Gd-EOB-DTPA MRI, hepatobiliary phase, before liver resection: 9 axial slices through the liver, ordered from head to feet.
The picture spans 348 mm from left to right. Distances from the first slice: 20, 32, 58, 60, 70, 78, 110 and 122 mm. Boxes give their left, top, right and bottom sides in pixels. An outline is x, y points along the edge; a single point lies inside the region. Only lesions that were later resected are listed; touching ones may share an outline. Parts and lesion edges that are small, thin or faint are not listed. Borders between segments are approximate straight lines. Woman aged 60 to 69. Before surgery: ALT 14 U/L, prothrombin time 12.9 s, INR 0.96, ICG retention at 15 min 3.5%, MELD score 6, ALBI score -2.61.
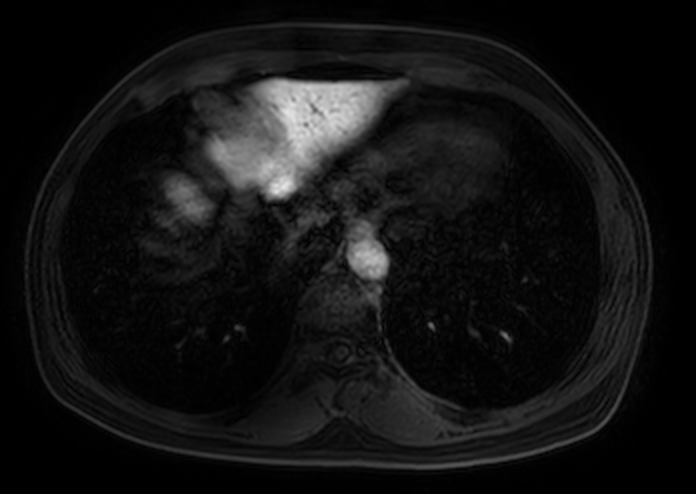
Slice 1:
Cuts Couinaud segments II, IV and VIII.
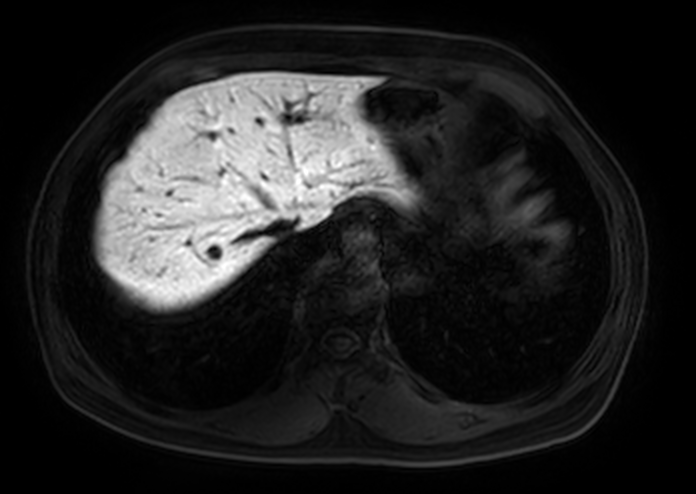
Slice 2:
Cuts Couinaud segments I, II, IV, VII and VIII.
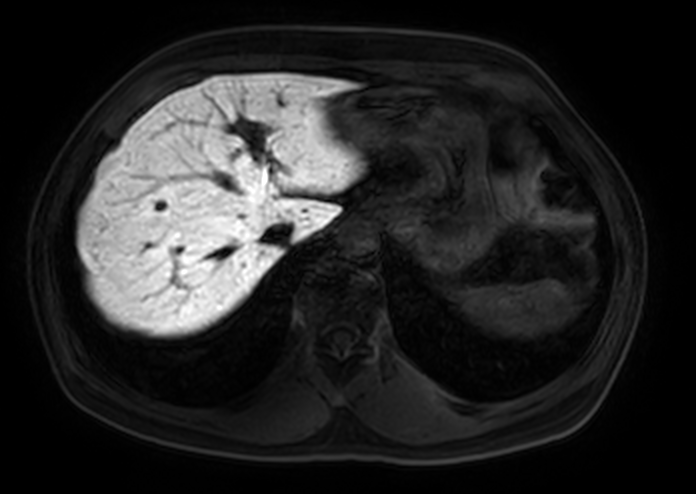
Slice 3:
Cuts Couinaud segments I, II, IV, VII and VIII.
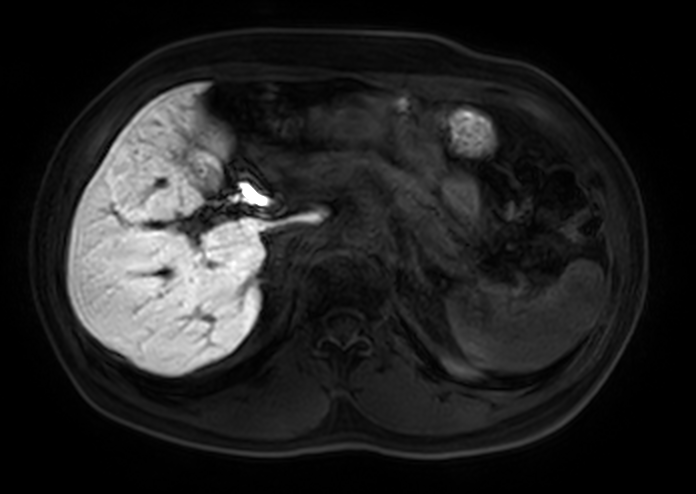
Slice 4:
Cuts Couinaud segments I, IV, V and VI. Lesion at left=104, top=142, right=135, bottom=187, located in Couinaud segment V, 24 mm across on this slice.
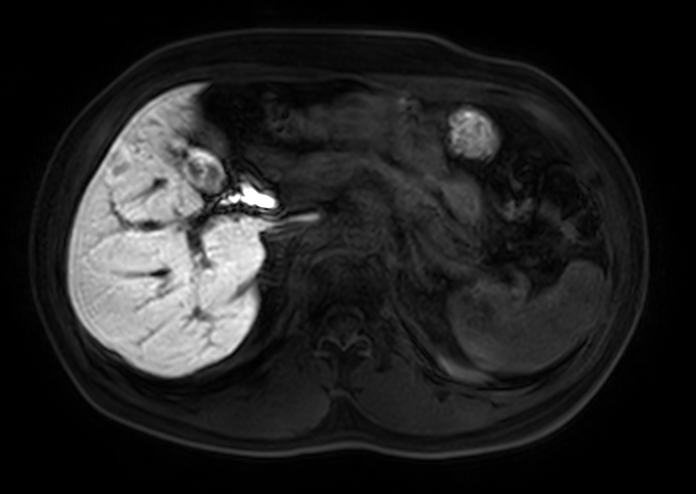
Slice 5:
Cuts Couinaud segments I, IV, V and VI. Lesion at left=100, top=140, right=135, bottom=185, in Couinaud segment V, longest diameter 24 mm here.
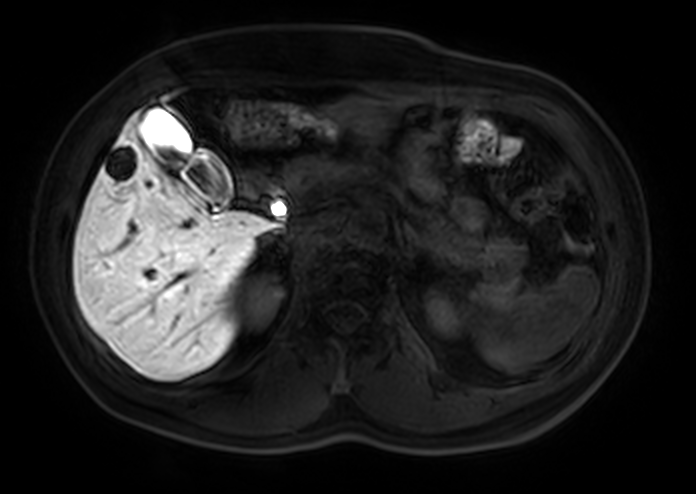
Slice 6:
Cuts Couinaud segments V and VI. Lesion at left=104, top=140, right=143, bottom=187, lying in Couinaud segment V, longest diameter 24 mm here, darker than the surrounding parenchyma.
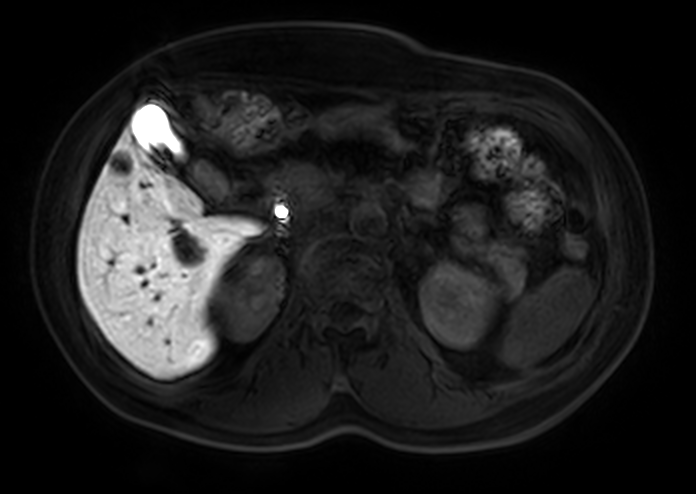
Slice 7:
Cuts Couinaud segments V and VI. Lesion at left=106, top=144, right=139, bottom=181, in Couinaud segment V, 20 mm across on this slice.
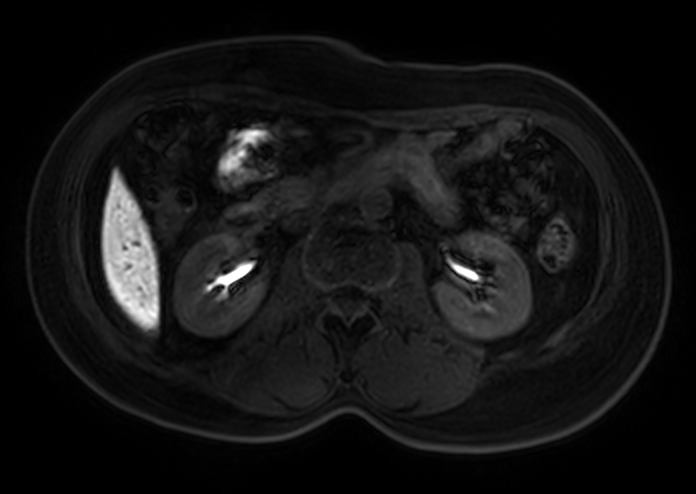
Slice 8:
Cuts the liver.
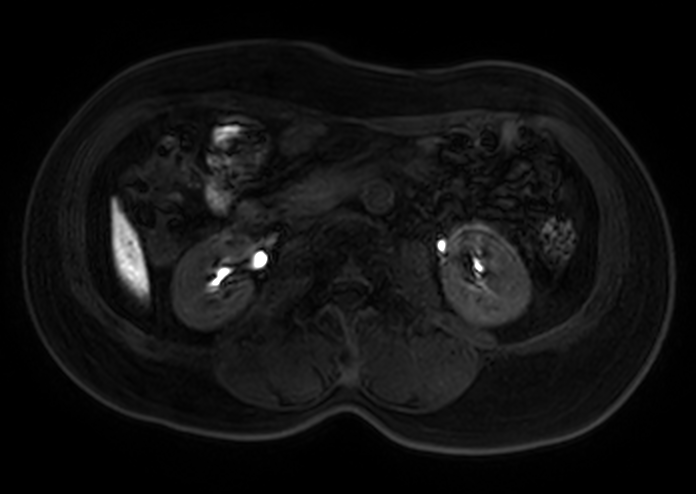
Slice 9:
Cuts the liver.
Impression: lesion in Couinaud segment V, up to 25 mm across; later resected. Pathology after resection: perivascular epithelioid cell neoplasms.
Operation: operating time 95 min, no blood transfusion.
Outcome: no grade B/C post-hepatectomy liver failure.